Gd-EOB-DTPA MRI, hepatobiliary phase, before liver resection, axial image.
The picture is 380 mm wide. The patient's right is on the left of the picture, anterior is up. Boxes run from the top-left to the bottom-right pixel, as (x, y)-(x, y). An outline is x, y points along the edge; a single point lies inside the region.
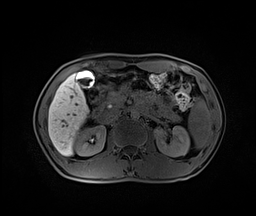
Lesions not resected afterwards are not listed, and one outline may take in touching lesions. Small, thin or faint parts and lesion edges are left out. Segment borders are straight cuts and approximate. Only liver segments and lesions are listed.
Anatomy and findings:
- Segment V: outline (71, 75) (74, 76) (74, 81) (78, 85) (83, 94) (88, 110) (87, 112) (85, 115) (49, 115) (49, 108) (54, 99) (58, 88)
- Segment VI: outline (72, 115) (85, 116) (85, 117) (74, 134) (71, 145) (72, 153) (69, 155) (64, 155) (56, 148) (49, 135) (48, 120) (49, 116)
No lesion that was later resected is cut by this slice.